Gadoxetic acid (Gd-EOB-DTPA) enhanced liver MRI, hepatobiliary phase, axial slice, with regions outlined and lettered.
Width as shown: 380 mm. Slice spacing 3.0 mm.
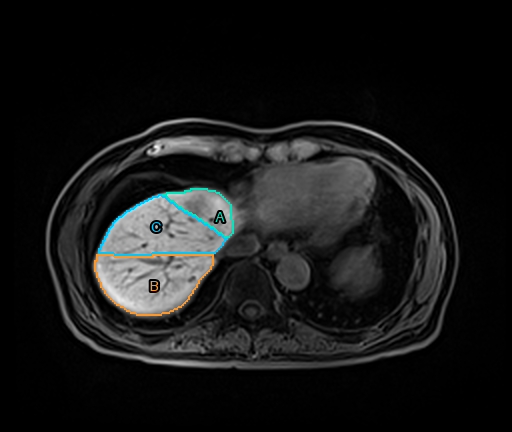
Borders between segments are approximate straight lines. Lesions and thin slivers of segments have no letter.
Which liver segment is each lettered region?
A: segment IV (left medial section)
B: segment VII (right posterior section, superior)
C: segment VIII (right anterior section, superior)